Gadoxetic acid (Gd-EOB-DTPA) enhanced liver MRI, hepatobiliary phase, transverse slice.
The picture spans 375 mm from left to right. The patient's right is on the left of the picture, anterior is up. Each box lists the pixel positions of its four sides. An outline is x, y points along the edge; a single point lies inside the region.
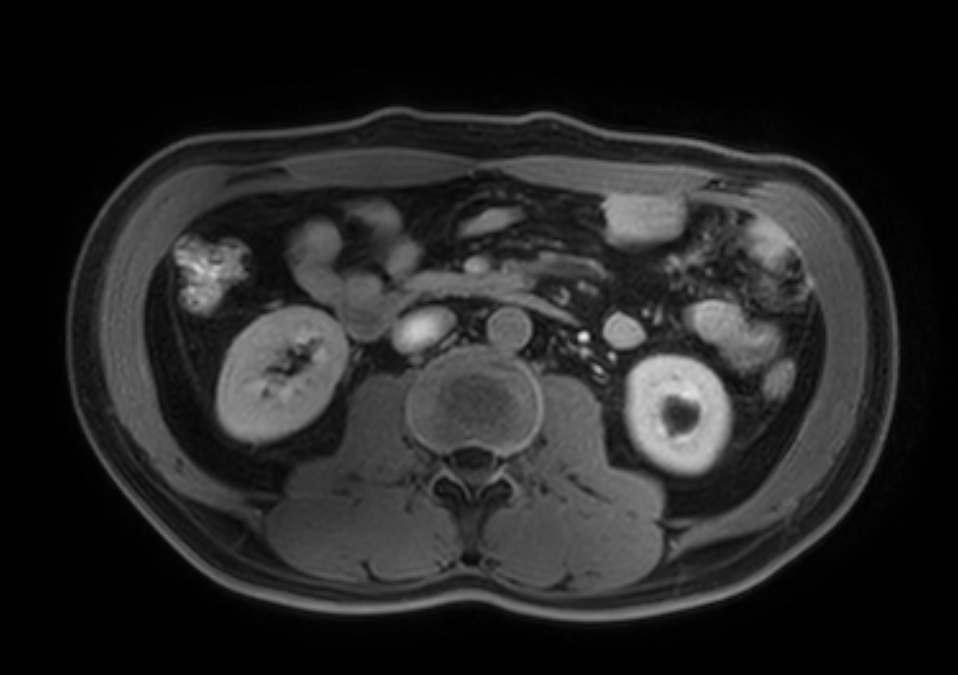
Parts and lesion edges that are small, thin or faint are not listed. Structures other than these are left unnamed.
Right back muscle group (paraspinal): outline (377, 481) (408, 484) (449, 513) (457, 534) (455, 549) (437, 573) (425, 578) (333, 578) (277, 554) (266, 532) (266, 518) (283, 501) (349, 494). Left back muscle group (paraspinal): outline (556, 477) (657, 528) (662, 548) (648, 577) (632, 586) (581, 592) (563, 582) (545, 590) (529, 588) (489, 570) (479, 540) (481, 527) (504, 503) (548, 494) (549, 482).